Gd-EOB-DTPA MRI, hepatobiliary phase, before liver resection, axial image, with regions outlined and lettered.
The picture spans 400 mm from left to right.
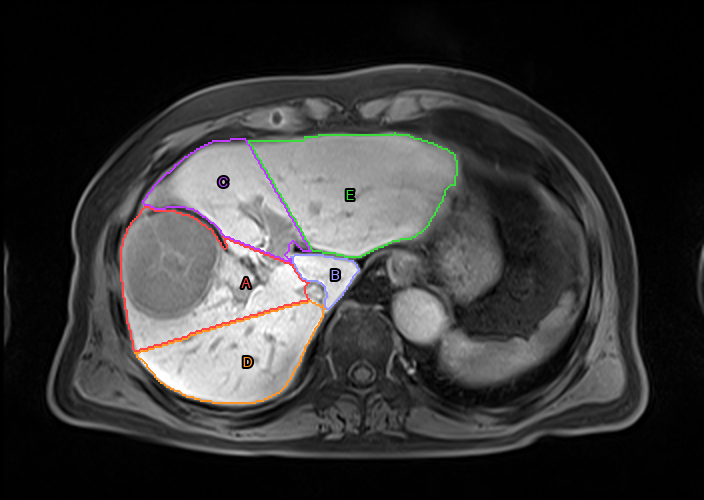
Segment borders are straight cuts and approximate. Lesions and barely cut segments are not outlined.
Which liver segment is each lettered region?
A: segment VIII
B: segment I
C: segment IV
D: segment VII
E: segment II